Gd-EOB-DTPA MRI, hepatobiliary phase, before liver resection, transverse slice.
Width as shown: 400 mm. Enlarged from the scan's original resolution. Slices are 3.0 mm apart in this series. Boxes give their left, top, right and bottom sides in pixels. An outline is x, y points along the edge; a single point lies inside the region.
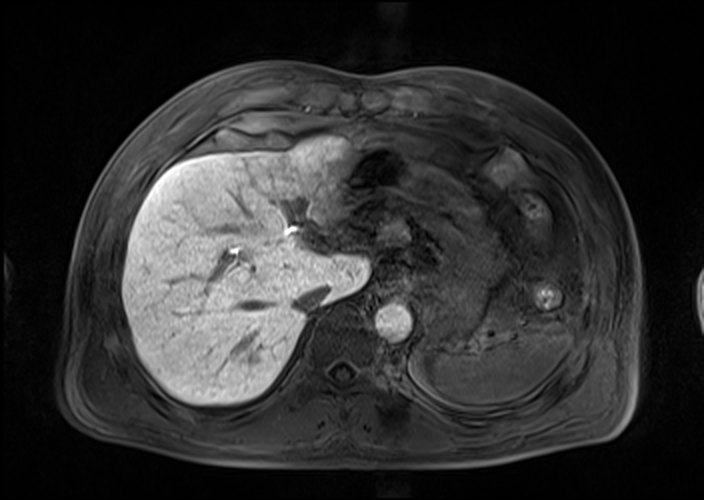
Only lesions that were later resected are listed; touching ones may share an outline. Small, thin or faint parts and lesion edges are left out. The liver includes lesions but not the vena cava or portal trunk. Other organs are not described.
The liver is seen at left=122, top=138, right=369, bottom=403. The spleen lies at left=432, top=338, right=563, bottom=401. Lesion: left=230, top=340, right=263, bottom=365, longest diameter 20 mm here, hypointense to the surrounding liver.